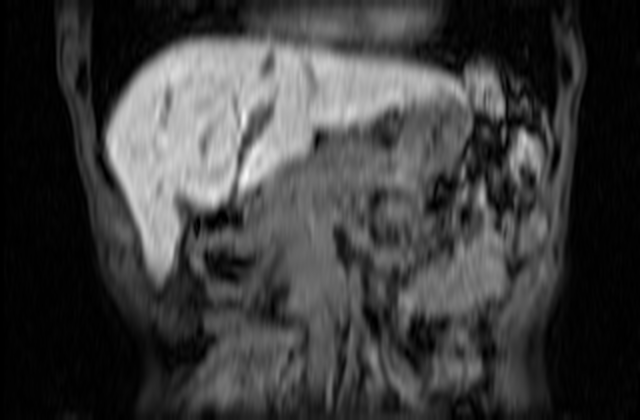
Gadoxetic acid (Gd-EOB-DTPA) enhanced liver MRI, hepatobiliary phase, coronal reformat.
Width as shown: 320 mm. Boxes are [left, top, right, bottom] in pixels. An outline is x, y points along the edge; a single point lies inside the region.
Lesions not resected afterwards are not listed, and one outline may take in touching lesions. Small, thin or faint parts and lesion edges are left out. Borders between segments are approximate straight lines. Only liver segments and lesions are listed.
{"segment 1": "outline 297,133 311,133 313,145 309,148 304,160 289,160 286,148 290,145 290,141 296,138", "segment 2": "outline 273,42 328,42 331,56 414,56 417,63 438,63 441,70 451,71 453,82 465,92 467,103 461,104 458,97 429,97 426,104 403,104 400,111 268,111 276,61", "segment 3": "outline 268,112 378,112 379,117 373,118 370,125 321,125 318,132 297,132 285,148 287,159 279,162 277,173 267,174 239,202 236,176 248,147 264,131", "segment 4": "outline 207,41 270,42 275,61 263,131 252,146 241,146 235,155 231,194 216,209 197,209 188,201 188,190 200,159 194,140 208,68", "segment 5": "outline 106,140 193,140 199,148 191,187 181,204 185,222 173,246 177,264 165,274 162,286 157,286 152,274 146,271 142,232 136,229 134,211 112,166", "segment 8": "outline 197,35 207,36 207,68 199,99 201,110 195,120 195,138 105,139 116,106 144,64 162,56 165,49 172,49 175,42 194,42"}